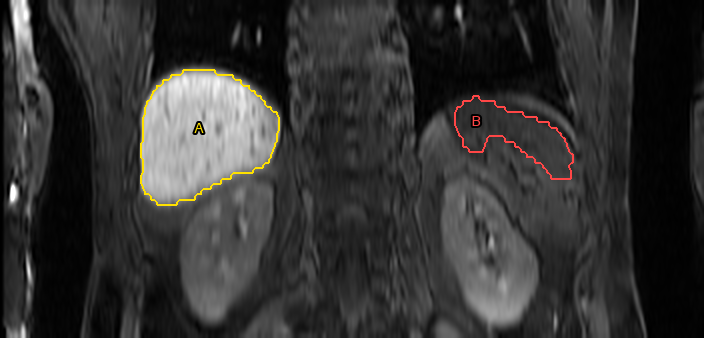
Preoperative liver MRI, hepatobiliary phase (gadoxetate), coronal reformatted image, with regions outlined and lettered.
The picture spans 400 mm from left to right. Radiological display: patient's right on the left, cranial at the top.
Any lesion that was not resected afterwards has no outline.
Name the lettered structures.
A: liver
B: spleen